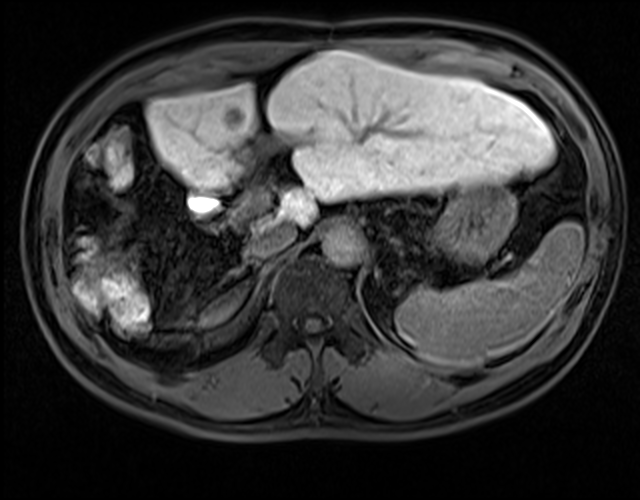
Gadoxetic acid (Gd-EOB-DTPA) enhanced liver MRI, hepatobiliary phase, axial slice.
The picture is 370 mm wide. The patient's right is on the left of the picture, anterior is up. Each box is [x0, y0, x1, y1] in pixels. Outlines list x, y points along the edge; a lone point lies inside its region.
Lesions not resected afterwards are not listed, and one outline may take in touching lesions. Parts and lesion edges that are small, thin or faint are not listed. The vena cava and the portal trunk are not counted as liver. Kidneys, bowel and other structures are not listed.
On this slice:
- Liver: outline 242,84 253,90 253,123 249,133 225,152 239,168 239,173 219,187 194,185 158,149 150,123 150,110 162,100 219,92 and outline 326,52 359,54 422,76 471,80 509,96 545,124 551,136 551,155 541,165 520,167 493,179 368,191 337,199 314,197 317,211 307,225 280,219 282,198 292,190 305,190 306,184 294,167 294,146 268,119 268,100 286,74
- Spleen: outline 558,226 579,228 579,261 563,295 523,337 475,355 444,355 426,351 404,335 398,323 398,312 410,298 459,294 472,284 509,284 530,265 548,234 553,234
- Liver lesion: outline 230,104 241,108 241,111 245,114 245,121 243,122 243,125 239,129 234,129 231,133 222,125 222,122 220,121 220,114 226,109 226,106 229,106; measuring 17 mm on this slice; hypointense relative to the liver